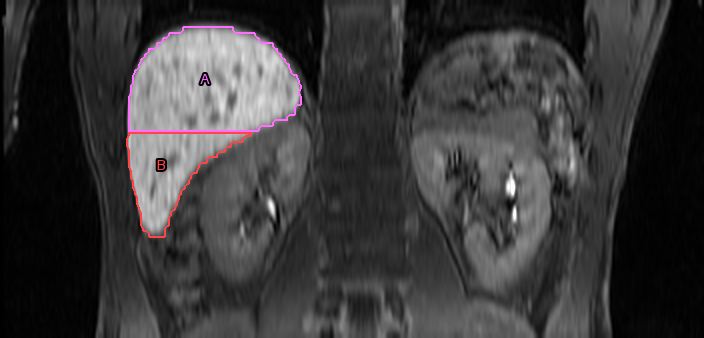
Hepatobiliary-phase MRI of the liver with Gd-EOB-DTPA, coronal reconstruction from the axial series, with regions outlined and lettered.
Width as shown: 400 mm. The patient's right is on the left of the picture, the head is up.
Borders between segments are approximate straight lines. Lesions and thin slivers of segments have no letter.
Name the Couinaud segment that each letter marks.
A: segment VII (right posterior section, superior)
B: segment VI (right posterior section, inferior)